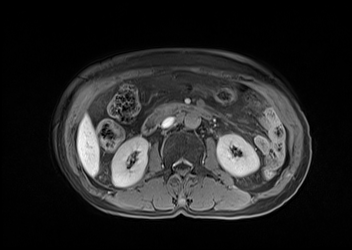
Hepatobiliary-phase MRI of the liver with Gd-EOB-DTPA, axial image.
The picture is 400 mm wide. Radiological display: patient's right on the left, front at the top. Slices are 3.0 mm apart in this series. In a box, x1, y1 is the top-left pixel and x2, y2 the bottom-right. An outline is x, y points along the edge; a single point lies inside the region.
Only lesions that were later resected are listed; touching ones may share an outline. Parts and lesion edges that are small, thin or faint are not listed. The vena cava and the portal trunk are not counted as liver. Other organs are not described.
{"liver": "x1=78 y1=116 x2=98 y2=175", "right paraspinal muscle group (erector spinae)": "x1=115 y1=179 x2=177 y2=209", "left paraspinal muscle group (erector spinae)": "x1=185 y1=178 x2=249 y2=209"}
No resected lesion lies on this slice.